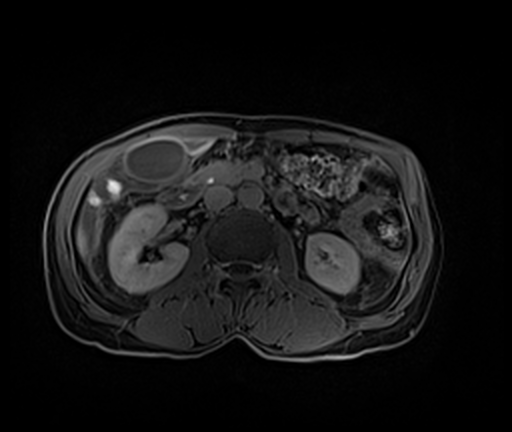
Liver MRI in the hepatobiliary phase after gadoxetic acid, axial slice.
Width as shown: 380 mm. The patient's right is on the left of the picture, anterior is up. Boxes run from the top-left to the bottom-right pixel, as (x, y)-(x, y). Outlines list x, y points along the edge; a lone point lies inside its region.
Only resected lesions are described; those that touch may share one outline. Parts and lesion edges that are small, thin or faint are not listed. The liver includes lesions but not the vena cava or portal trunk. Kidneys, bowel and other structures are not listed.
{"right paraspinal musculature": "(136, 294)-(229, 347)", "left paraspinal musculature": "(246, 296)-(345, 353)"}